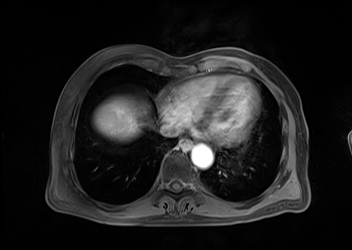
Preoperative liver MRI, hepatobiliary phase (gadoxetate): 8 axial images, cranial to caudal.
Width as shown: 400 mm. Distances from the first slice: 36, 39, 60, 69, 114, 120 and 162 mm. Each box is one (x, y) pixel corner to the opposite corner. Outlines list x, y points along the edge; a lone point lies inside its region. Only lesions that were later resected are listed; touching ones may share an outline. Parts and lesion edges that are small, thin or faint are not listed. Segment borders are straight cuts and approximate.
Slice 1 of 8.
Seen here: segments 4 and 8. Lesion at (96, 107) to (133, 137), located in segment 8, measuring 44 mm on this slice.
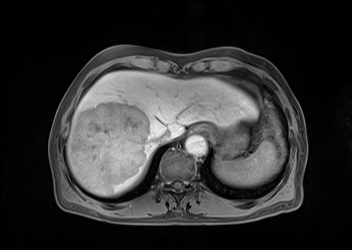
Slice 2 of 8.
Seen here: segments 1, 2, 4, 7 and 8. Lesion at (67, 101) to (149, 196), located in segment 8, extending into segment 7, 112 mm across on this slice.
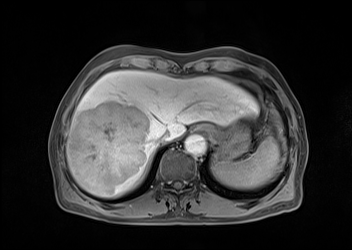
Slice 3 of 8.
Seen here: segments 1, 2, 4, 7 and 8. Lesion at (67, 100) to (148, 197), lying in segments 7 and 8, measuring 113 mm on this slice.
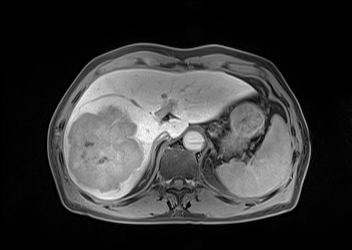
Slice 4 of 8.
Seen here: segments 1, 2, 4, 7 and 8. Lesion at (66, 107) to (143, 193), lying in segments 7 and 8, longest diameter 101 mm here.
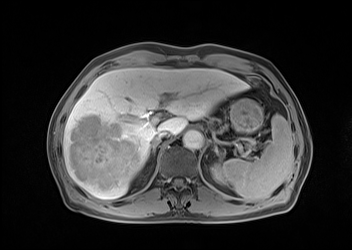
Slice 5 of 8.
Seen here: segments 1, 3, 4, 5 and 6. Lesion at (69, 115) to (139, 190), in segments 5 and 6, longest diameter 88 mm here.
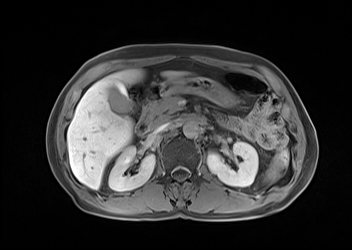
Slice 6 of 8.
Seen here: segments 3, 4, 5 and 6.
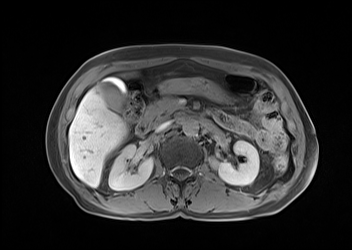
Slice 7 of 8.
Seen here: segments 5 and 6.
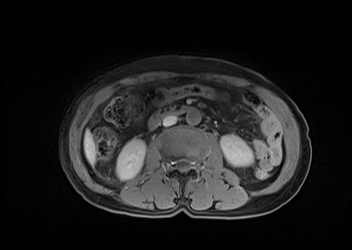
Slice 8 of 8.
Seen here: the liver.
Impression: lesion in segments 7 and 8, up to 113 mm across; later resected. Pathology result on record: hepatocellular carcinoma.